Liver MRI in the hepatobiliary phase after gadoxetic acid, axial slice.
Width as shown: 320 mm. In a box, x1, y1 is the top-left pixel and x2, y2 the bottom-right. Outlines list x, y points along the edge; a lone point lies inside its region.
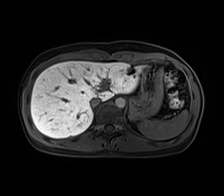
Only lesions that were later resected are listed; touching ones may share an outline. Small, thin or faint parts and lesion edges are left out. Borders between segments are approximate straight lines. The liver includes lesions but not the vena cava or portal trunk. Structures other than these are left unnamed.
The liver is seen at outline 71,61 98,63 118,62 133,66 147,65 147,67 140,73 138,81 131,91 115,93 106,100 102,100 97,96 92,97 88,102 92,112 92,118 89,125 84,130 78,134 66,137 52,137 40,131 33,120 31,114 33,87 37,78 43,71 58,63. The spleen occupies outline 184,110 187,111 187,120 182,130 176,135 169,138 150,137 138,127 139,124 145,122 167,122 178,117.